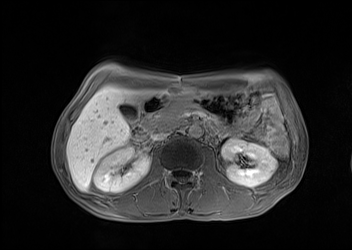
Preoperative liver MRI, hepatobiliary phase (gadoxetate), axial image.
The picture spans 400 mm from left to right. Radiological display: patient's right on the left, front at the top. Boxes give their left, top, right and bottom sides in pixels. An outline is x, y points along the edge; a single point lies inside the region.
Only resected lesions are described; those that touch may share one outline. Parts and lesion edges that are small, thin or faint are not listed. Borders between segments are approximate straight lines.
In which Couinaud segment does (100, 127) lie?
Segment V.
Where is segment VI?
Outline (103, 153) (105, 153) (97, 160) (93, 169) (88, 191) (80, 190) (72, 178) (68, 162).
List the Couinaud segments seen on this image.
Segments IV, V and VI.